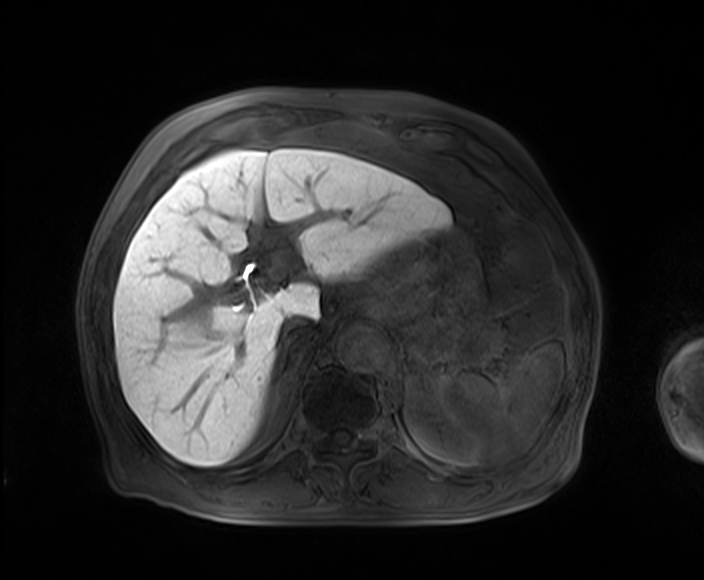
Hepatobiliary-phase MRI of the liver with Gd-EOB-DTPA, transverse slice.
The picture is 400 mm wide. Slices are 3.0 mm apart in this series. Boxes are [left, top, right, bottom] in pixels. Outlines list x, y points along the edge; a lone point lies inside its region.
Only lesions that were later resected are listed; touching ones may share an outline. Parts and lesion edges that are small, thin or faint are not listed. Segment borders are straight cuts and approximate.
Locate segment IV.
Outline 234,150 267,152 263,164 263,203 267,215 247,222 245,247 228,257 172,209 162,196 192,166.
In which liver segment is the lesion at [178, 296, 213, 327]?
Segment VIII.
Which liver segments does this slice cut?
Segments I, III, IV, VII and VIII.
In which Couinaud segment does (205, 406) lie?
Segment VII.
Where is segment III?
Outline 274,148 337,152 391,170 443,202 451,214 451,221 447,227 414,239 401,249 390,249 369,269 349,281 322,281 308,269 296,247 296,226 278,223 266,213 264,164 268,152.